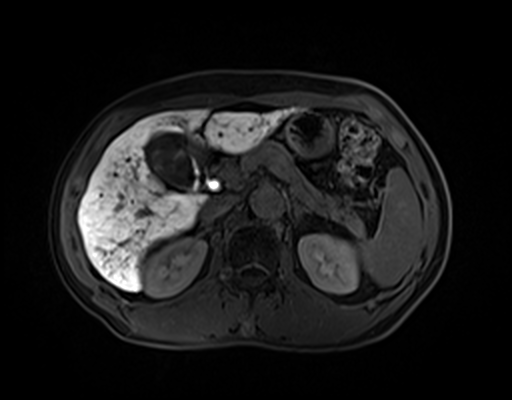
Liver MRI in the hepatobiliary phase after gadoxetic acid, axial slice.
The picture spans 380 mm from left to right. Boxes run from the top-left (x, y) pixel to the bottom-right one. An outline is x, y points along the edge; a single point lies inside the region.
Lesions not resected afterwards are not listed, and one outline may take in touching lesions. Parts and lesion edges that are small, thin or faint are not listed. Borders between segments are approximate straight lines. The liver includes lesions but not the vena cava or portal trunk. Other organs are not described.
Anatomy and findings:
- Liver: outline 192,110 205,112 199,125 170,125 152,131 143,144 143,161 151,179 164,192 203,199 189,227 152,241 141,252 137,260 139,289 122,289 106,279 86,253 78,212 88,182 106,148 134,124 156,114 187,114 and outline 276,110 291,111 280,117 277,123 270,127 255,145 248,147 245,151 236,151 235,153 226,151 217,145 212,145 206,137 206,124 218,112 269,114
- Spleen: outline 394,168 399,168 407,176 415,194 419,212 419,243 407,271 391,285 384,285 374,279 368,271 366,262 362,261 362,246 367,246 376,237 386,209 388,174
- Right paraspinal muscle group: outline 212,292 219,292 224,308 230,300 243,298 245,302 245,315 227,333 224,331 197,337 166,335 150,331 132,319 132,312 163,310
- Left paraspinal muscle group: outline 264,294 273,294 277,298 275,305 278,308 286,294 305,294 328,306 367,312 367,319 361,327 341,337 286,339 278,337 275,333 268,333 254,313 254,300
This slice passes through no resected lesion.